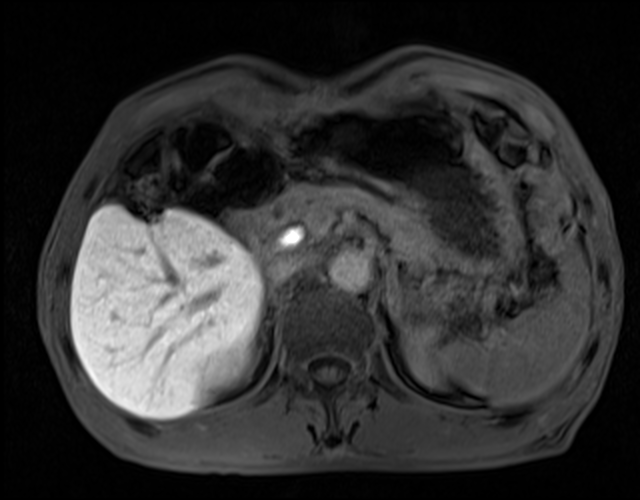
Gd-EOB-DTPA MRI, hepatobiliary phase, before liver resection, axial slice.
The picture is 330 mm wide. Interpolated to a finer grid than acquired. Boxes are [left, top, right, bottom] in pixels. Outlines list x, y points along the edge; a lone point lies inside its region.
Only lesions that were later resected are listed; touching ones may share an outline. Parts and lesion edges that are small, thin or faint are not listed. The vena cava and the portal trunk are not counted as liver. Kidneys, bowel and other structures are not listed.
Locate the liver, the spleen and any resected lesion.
The liver lies at outline 112,202 121,202 148,222 163,220 172,208 199,212 241,244 261,278 261,297 253,329 211,360 197,380 195,407 179,419 138,417 112,403 86,373 74,343 70,288 74,283 78,248 90,216 100,206. The spleen occupies outline 572,248 583,254 589,270 589,321 557,379 535,399 504,403 450,375 442,356 458,340 487,344 496,328 507,332 524,310 547,308 558,299 564,291 558,260.